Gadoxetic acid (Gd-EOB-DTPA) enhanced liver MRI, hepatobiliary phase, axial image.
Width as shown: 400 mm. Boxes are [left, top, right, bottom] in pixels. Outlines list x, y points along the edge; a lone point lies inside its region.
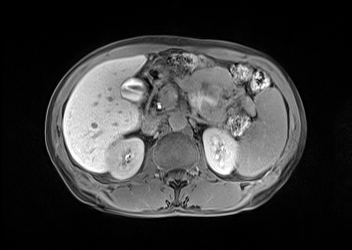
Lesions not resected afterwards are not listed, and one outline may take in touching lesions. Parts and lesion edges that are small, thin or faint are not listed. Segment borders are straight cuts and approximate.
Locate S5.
Outline 101,63 108,66 122,80 116,87 116,95 122,101 136,108 138,120 65,139 63,117 67,103 79,81 87,72.
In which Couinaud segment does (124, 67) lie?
S4.
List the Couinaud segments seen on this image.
S4, S5 and S6.
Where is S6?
Outline 137,121 138,121 137,124 132,130 123,134 121,138 115,140 109,147 106,153 105,172 94,172 80,166 72,157 66,145 65,140.